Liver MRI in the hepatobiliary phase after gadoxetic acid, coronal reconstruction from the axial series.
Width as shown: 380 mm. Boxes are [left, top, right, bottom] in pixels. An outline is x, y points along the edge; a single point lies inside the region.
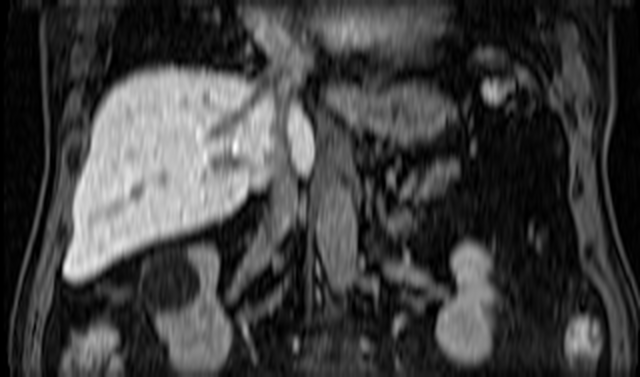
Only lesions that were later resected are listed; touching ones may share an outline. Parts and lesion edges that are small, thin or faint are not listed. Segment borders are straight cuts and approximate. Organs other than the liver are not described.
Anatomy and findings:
- Segment 1: (297, 134)
- Segment 4: (254, 121)
- Segment 5: (126, 201)
- Segment 8: (158, 111)
No lesion that was later resected is cut by this slice.